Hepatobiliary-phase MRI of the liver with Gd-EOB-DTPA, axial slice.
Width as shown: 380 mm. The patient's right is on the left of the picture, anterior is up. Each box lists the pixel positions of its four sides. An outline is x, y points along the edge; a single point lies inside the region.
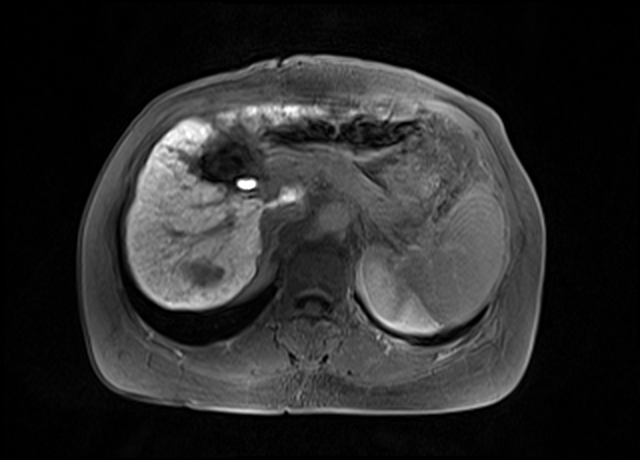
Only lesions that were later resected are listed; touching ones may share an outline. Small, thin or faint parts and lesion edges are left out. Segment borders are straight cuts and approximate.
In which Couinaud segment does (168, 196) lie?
Segment V.
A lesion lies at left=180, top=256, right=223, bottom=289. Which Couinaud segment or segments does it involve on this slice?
Segment VI.
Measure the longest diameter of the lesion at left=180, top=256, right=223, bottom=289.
About 26 mm.
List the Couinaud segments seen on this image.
Segments I, III, IV, V and VI.
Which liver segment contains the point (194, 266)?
Segment VI.
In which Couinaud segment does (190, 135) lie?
Segment IV.